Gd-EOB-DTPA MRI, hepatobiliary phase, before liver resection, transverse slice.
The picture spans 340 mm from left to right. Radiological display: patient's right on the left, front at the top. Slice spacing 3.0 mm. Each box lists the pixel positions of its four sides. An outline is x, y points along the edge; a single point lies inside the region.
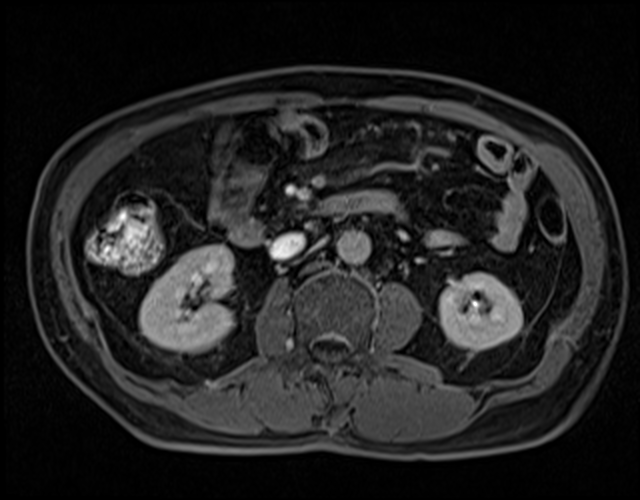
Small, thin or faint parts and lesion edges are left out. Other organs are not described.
The right paraspinal musculature occupies left=182, top=374, right=325, bottom=433. The left paraspinal musculature lies at left=340, top=376, right=473, bottom=437.